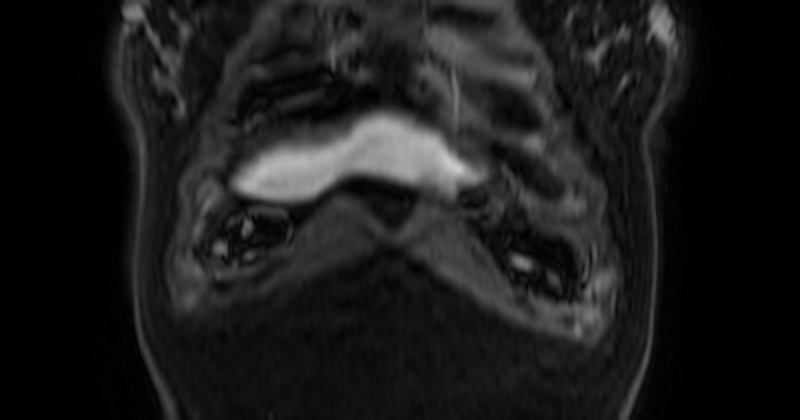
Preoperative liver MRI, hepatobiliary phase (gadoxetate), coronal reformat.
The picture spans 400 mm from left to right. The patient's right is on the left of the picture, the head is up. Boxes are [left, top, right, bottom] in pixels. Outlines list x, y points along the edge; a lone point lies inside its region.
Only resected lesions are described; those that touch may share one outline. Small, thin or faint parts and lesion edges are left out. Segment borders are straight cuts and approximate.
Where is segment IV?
Outline 279,148 312,148 315,152 293,181 287,199 263,199 243,191 238,186 238,177 261,156.
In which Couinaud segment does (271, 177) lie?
Segment IV.
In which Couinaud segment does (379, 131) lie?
Segment II.
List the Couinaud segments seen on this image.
Segments II, III and IV.
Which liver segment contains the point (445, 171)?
Segment III.